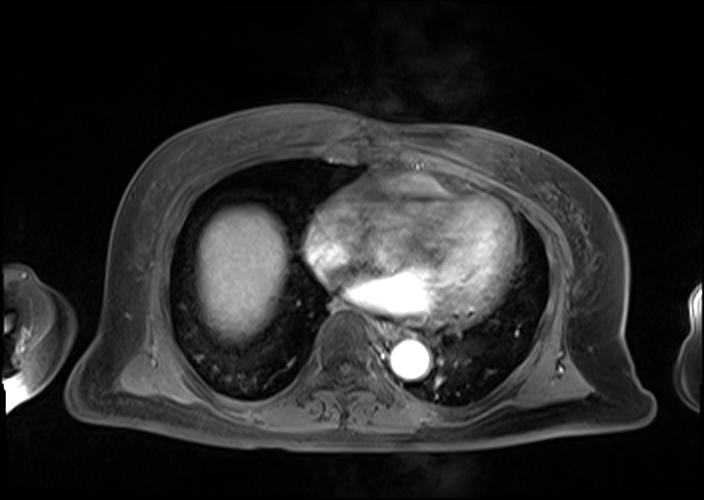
Gadoxetic acid (Gd-EOB-DTPA) enhanced liver MRI, hepatobiliary phase, axial slice.
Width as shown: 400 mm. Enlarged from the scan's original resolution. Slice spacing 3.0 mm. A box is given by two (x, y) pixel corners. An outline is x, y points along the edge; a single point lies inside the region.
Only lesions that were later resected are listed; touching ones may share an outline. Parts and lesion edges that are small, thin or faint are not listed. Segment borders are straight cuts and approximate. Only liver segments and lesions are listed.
Segment IV (left medial section) lies at outline (234, 212) (263, 214) (271, 222) (279, 239) (228, 215). Segment VII (right posterior section, superior) is seen at outline (272, 280) (275, 283) (271, 301) (259, 323) (249, 331) (226, 331) (210, 315) (206, 305) (208, 296). Segment VIII (right anterior section, superior) is seen at outline (226, 216) (281, 242) (279, 273) (271, 281) (208, 295) (208, 234) (212, 226).